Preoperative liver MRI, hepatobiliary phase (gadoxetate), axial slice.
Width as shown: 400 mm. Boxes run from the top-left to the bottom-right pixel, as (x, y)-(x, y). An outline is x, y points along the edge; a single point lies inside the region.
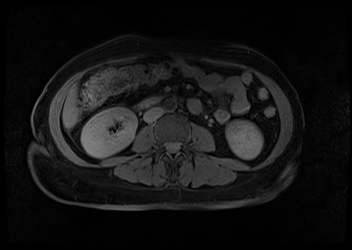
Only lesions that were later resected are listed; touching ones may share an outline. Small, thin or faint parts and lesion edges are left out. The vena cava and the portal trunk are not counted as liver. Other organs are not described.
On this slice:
- Liver: outline (73, 88) (76, 89) (75, 104) (77, 107) (77, 110) (80, 112) (81, 114) (78, 120) (74, 124) (68, 127) (64, 121) (63, 113) (65, 109) (66, 102) (69, 97) (71, 90)
- Right paraspinal muscle group: outline (148, 158) (150, 159) (151, 168) (159, 162) (162, 164) (164, 177) (163, 182) (159, 185) (153, 185) (151, 182) (148, 185) (144, 181) (137, 180) (130, 182) (114, 174) (117, 167)
- Left paraspinal muscle group: outline (195, 158) (202, 158) (218, 167) (226, 169) (234, 176) (231, 180) (221, 184) (201, 183) (198, 186) (193, 187) (193, 184) (190, 180) (186, 185) (183, 185) (179, 181) (179, 169) (183, 163) (189, 163) (193, 172) (195, 170)